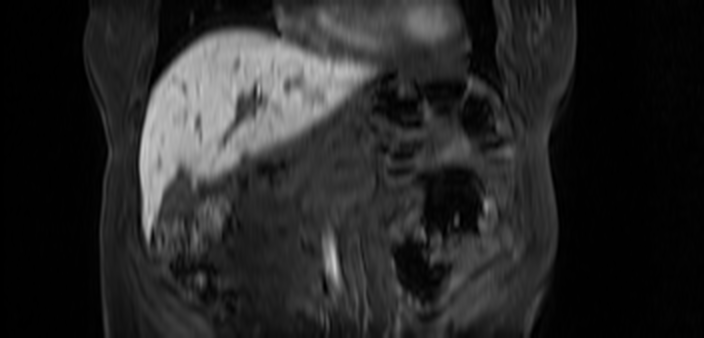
Gd-EOB-DTPA MRI, hepatobiliary phase, before liver resection, coronal reconstruction from the axial series.
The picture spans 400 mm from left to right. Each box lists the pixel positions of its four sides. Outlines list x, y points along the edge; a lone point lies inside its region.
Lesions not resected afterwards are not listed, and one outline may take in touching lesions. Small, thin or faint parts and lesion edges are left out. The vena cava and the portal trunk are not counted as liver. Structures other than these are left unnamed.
Liver: outline (231, 26) (248, 26) (251, 32) (278, 37) (297, 53) (320, 58) (323, 63) (364, 63) (369, 77) (323, 120) (315, 120) (286, 142) (272, 142) (260, 152) (243, 152) (228, 173) (175, 168) (147, 242) (138, 154) (150, 96) (186, 48) (213, 32) (228, 32).
This slice passes through no resected lesion.